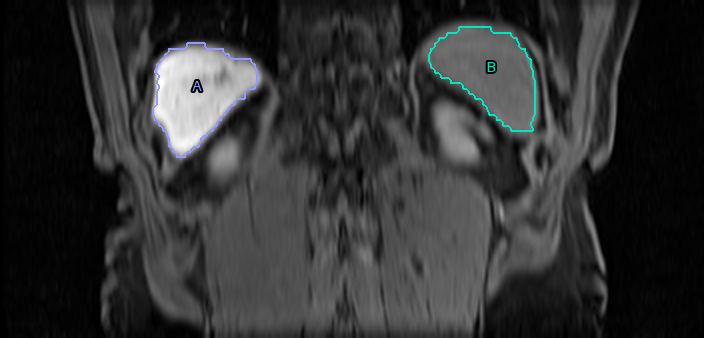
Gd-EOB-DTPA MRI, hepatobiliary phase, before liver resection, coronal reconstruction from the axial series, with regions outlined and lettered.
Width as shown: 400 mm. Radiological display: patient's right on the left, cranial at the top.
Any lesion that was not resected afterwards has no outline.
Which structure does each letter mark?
A: liver
B: spleen